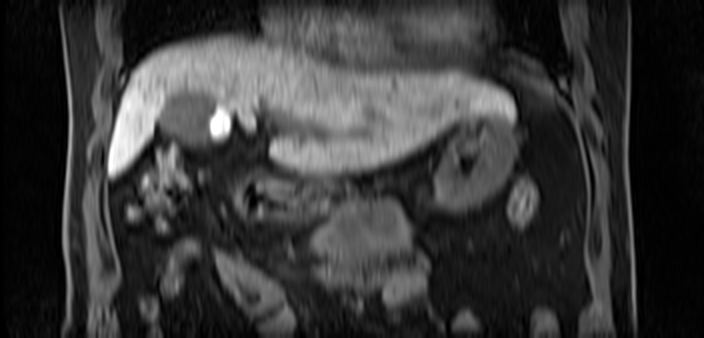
Gd-EOB-DTPA MRI, hepatobiliary phase, before liver resection, coronal reconstruction from the axial series.
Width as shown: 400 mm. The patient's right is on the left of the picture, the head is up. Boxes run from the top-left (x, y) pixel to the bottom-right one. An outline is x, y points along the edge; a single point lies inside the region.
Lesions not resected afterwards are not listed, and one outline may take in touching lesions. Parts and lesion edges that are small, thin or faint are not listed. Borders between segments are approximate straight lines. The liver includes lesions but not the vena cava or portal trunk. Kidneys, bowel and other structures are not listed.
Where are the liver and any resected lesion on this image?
Liver: outline 217,37 295,48 331,69 466,69 507,91 515,125 465,115 396,163 336,179 297,179 270,157 280,125 272,110 259,110 255,125 243,126 224,99 171,94 157,107 135,162 108,178 108,149 136,64 171,42.
This slice passes through no resected lesion.